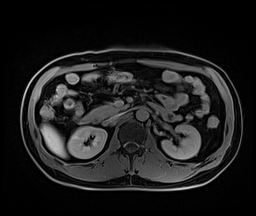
Preoperative liver MRI, hepatobiliary phase (gadoxetate), axial slice.
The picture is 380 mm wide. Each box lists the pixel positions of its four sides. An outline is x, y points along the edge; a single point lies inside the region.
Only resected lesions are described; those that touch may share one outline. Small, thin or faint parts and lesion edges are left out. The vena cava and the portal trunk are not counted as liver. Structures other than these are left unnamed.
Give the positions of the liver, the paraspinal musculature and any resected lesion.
The liver lies at outline (45, 124) (51, 125) (58, 132) (61, 137) (61, 143) (69, 155) (68, 157) (63, 158) (56, 155) (47, 146) (41, 129) (41, 127). The right paraspinal musculature lies at left=66, top=155, right=128, bottom=180. The left paraspinal musculature lies at left=134, top=153, right=190, bottom=181.
No lesion that was later resected is cut by this slice.